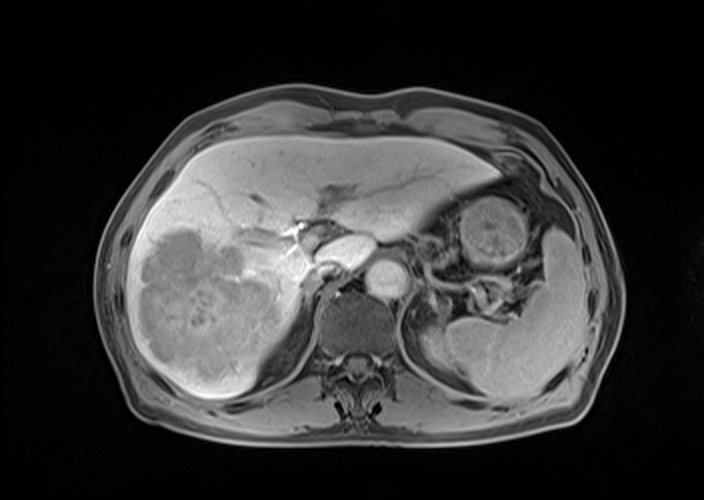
Hepatobiliary-phase MRI of the liver with Gd-EOB-DTPA, axial slice.
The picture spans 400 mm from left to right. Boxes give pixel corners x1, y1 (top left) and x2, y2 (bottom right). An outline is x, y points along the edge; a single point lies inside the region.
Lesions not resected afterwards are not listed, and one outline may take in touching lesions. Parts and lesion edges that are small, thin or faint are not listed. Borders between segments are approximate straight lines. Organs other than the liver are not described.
Segment I (caudate lobe) lies at x1=314 y1=234 x2=375 y2=269. Segment III (left lateral section, inferior): x1=332 y1=138 x2=499 y2=239. Segment IV (left medial section) is seen at outline 256,136 307,136 335,142 335,185 323,188 315,215 293,221 284,219 200,155 222,142. Segment V (right anterior section, inferior) is seen at outline 196,156 209,160 287,220 297,230 297,241 309,256 309,269 299,283 291,287 134,327 132,252 138,234 152,208. Segment VI (right posterior section, inferior) occupies outline 292,286 297,286 297,293 287,323 259,358 251,387 237,395 225,399 196,397 162,373 136,345 134,328 138,326. Hepatic lesion: x1=138 y1=230 x2=279 y2=381, located in segments V and VI, 88 mm across on this slice.